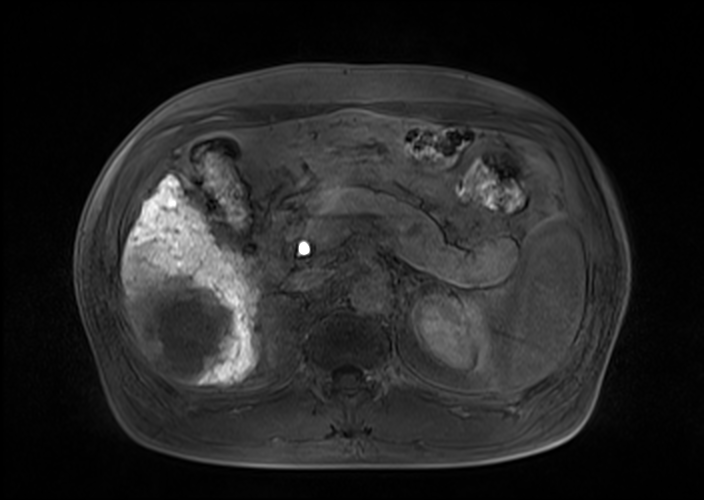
Preoperative liver MRI, hepatobiliary phase (gadoxetate), transverse slice.
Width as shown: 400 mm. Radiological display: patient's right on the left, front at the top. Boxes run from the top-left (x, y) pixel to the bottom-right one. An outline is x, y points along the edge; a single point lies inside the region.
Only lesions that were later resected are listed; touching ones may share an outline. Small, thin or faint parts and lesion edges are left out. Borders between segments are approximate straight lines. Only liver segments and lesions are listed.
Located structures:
- Segment V: (124, 174) to (257, 293)
- Segment VI: (126, 288) to (259, 385)
- Liver lesion: (134, 284) to (235, 385); located in segment VI; measuring 59 mm on this slice; hypointense relative to the liver